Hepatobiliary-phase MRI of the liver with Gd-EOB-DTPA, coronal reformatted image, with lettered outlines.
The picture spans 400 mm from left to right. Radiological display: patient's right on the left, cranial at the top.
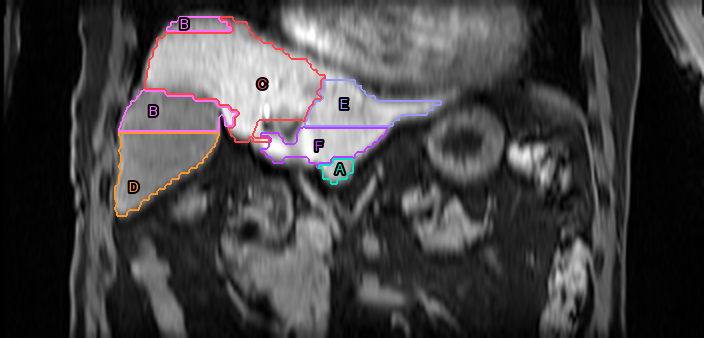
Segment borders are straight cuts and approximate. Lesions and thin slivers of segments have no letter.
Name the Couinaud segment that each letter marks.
A: segment 1
B: segment 8
C: segment 4
D: segment 5
E: segment 2
F: segment 3